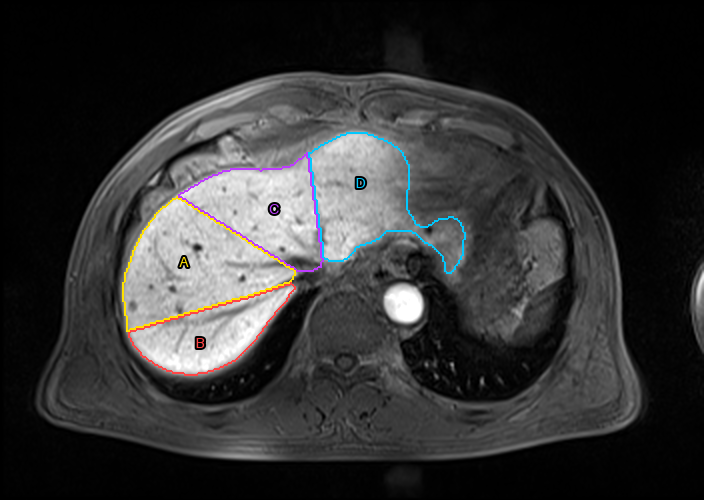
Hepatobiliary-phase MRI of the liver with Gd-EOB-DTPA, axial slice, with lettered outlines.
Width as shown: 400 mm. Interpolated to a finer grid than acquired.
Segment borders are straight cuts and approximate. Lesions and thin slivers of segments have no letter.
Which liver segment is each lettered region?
A: segment VIII
B: segment VII
C: segment IV
D: segment II